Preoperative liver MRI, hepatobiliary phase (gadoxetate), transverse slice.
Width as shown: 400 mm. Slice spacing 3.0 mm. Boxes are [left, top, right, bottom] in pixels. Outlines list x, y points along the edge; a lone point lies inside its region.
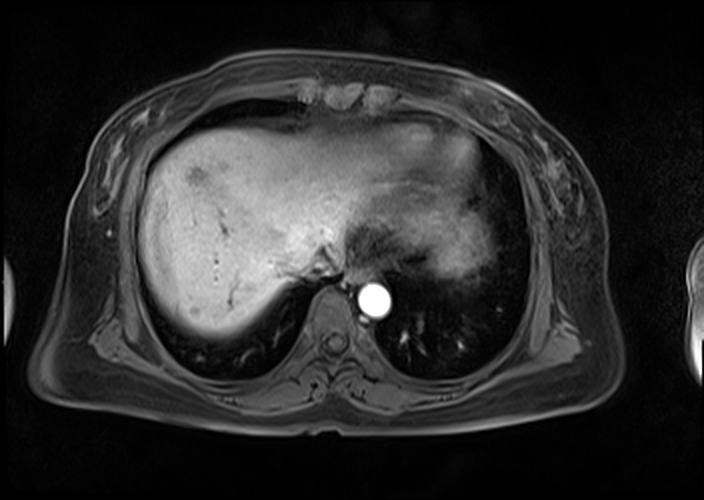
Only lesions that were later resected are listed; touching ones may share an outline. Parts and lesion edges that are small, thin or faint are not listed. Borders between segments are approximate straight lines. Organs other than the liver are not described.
Segment II lies at (340, 198). Segment IV: (293, 179). Segment VII is seen at (213, 310). Segment VIII is seen at (204, 225). Lesion 1 lies at [186, 168, 207, 185], in segment VIII, longest diameter 14 mm here, darker than the surrounding parenchyma. Lesion 2: [190, 306, 199, 315], in segment VII, longest diameter 6 mm here, hypointense relative to the liver.